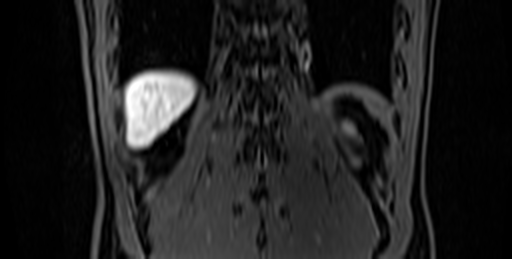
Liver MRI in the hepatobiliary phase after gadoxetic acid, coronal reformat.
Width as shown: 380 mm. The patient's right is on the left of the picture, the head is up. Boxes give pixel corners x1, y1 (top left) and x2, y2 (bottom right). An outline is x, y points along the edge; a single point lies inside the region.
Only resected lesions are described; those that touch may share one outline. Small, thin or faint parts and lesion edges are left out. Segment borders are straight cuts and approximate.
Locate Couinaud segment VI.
Outline 127,93 193,93 193,95 189,104 181,110 179,116 175,116 169,122 167,128 163,128 160,133 156,133 146,145 129,145 126,136 128,132.
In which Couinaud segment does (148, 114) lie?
Couinaud segment VI.
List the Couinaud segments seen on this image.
Couinaud segments VI and VII.